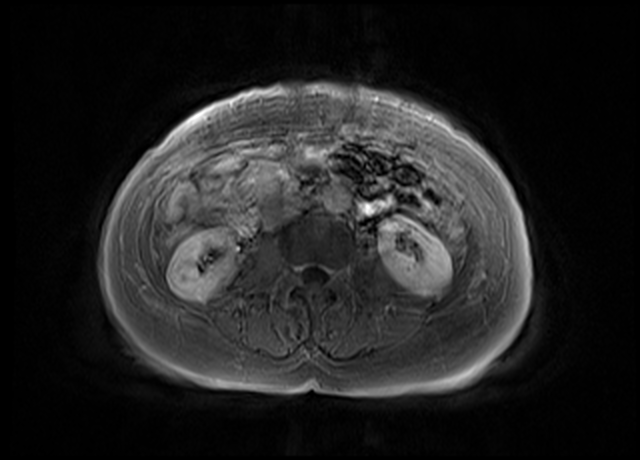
Preoperative liver MRI, hepatobiliary phase (gadoxetate), axial slice.
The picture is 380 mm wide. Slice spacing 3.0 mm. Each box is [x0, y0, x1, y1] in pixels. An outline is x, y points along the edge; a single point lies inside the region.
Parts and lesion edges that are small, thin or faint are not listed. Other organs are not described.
Findings:
- Right back muscle group (paraspinal): (277, 335)
- Left back muscle group (paraspinal): (344, 338)